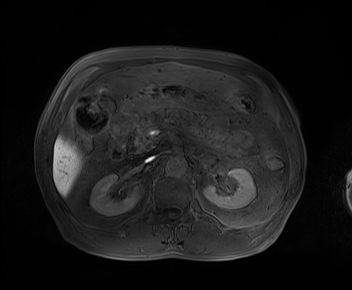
Liver MRI in the hepatobiliary phase after gadoxetic acid, axial image.
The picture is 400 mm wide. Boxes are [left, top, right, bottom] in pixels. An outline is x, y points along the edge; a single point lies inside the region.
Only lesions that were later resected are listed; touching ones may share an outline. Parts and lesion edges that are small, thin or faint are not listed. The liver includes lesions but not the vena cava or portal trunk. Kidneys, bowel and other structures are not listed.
{"liver": "[53, 135, 83, 196]", "right paraspinal muscle group (erector spinae)": "[97, 225, 169, 250]", "left paraspinal muscle group (erector spinae)": "[178, 221, 248, 252]"}